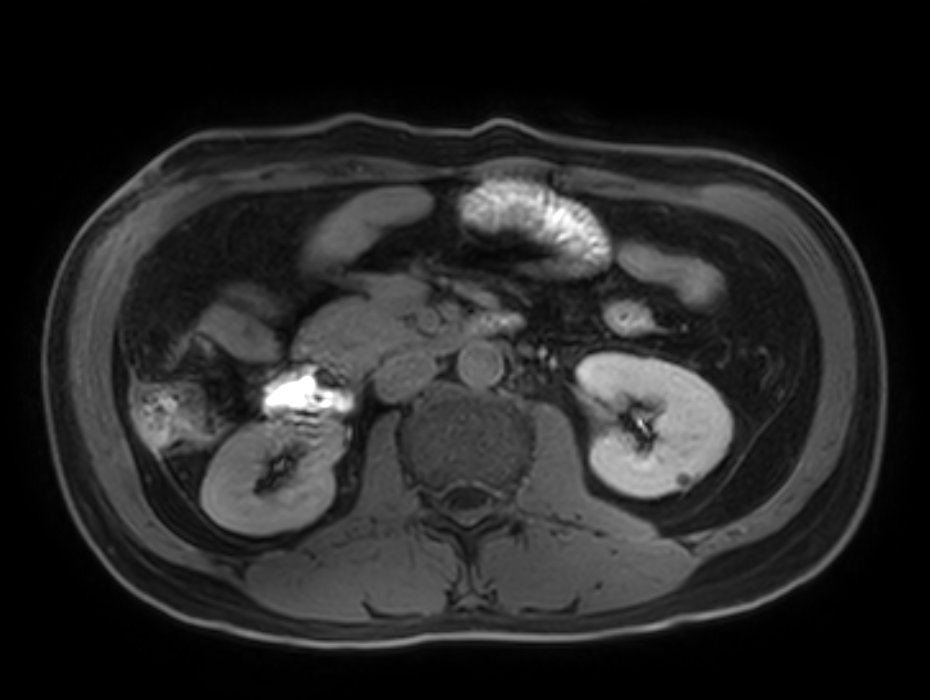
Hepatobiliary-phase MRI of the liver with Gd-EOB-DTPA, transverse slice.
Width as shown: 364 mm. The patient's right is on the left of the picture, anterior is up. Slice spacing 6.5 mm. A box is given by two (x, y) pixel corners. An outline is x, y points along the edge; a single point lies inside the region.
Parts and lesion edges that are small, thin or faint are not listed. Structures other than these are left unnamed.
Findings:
- Right back muscle group (paraspinal): outline (365, 517) (399, 523) (447, 544) (456, 581) (441, 609) (430, 614) (387, 614) (369, 608) (364, 617) (318, 617) (269, 607) (251, 590) (247, 570) (253, 563) (285, 559) (343, 523)
- Left back muscle group (paraspinal): outline (533, 518) (597, 538) (671, 541) (685, 550) (688, 567) (665, 591) (630, 602) (592, 610) (574, 610) (568, 604) (552, 610) (504, 607) (482, 583) (484, 552) (497, 539) (525, 539)